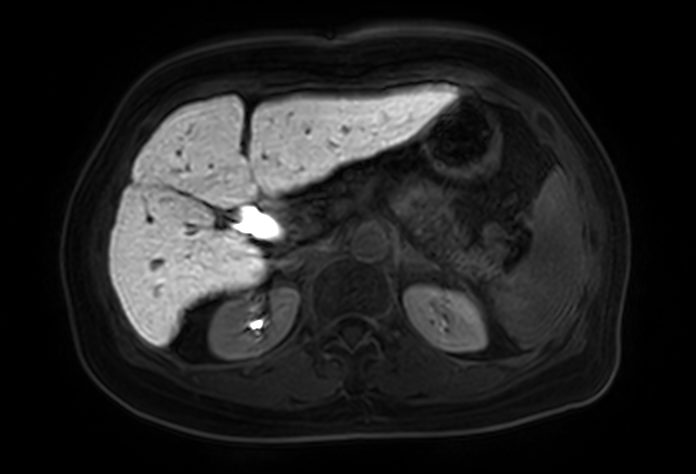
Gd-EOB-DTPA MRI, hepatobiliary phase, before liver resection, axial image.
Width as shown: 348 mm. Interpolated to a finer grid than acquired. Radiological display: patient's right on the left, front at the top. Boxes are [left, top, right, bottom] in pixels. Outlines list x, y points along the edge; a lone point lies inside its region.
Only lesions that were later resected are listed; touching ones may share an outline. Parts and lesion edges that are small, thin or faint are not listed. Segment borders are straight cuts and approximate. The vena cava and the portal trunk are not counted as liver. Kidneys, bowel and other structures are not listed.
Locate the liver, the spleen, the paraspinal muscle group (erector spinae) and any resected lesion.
The liver is seen at outline 432,84 459,95 403,141 340,161 325,177 275,197 258,191 231,209 208,205 212,230 239,232 261,250 259,277 196,297 161,345 136,331 110,277 110,240 134,160 164,118 194,100 235,94 243,106 239,151 249,162 250,126 264,102 385,96. The spleen is seen at [494, 174, 581, 343]. The right paraspinal muscle group (erector spinae) lies at outline 300,352 307,352 322,368 332,362 339,364 341,375 333,393 323,399 298,399 290,395 285,405 262,405 210,389 194,379 202,374 237,374 244,380 255,380 275,372 280,362. The left paraspinal muscle group (erector spinae) occupies [366, 338, 505, 395].
No resected lesion lies on this slice.